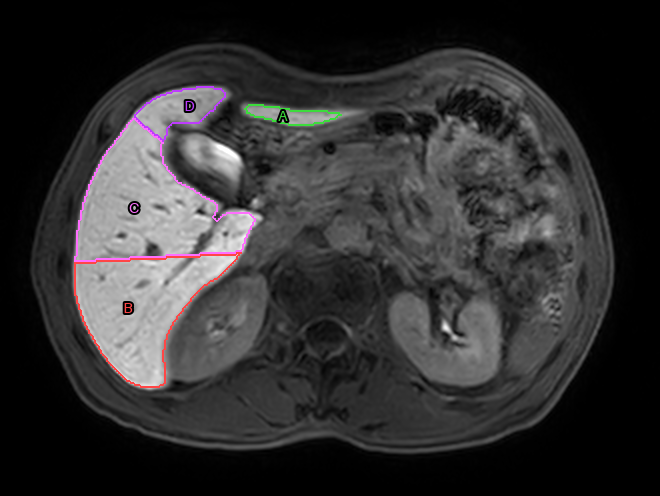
Gadoxetic acid (Gd-EOB-DTPA) enhanced liver MRI, hepatobiliary phase, axial image, with lettered outlines.
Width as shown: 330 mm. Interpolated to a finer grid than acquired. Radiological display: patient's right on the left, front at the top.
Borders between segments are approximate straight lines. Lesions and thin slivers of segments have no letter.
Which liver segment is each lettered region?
A: segment III
B: segment VI
C: segment V
D: segment IV